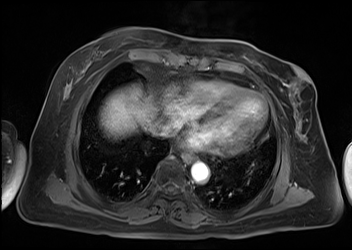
Liver MRI in the hepatobiliary phase after gadoxetic acid: 8 axial slices through the liver, ordered from head to feet.
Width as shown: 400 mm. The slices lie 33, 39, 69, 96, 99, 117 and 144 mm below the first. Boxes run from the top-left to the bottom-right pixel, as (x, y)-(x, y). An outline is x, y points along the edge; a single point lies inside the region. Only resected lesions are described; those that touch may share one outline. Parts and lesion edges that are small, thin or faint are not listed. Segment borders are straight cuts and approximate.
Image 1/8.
Seen here: segments IV and VIII.
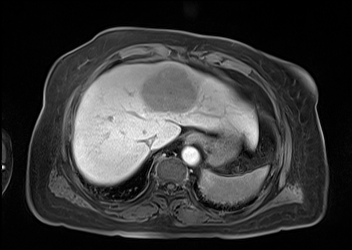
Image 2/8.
Seen here: segments I, II, IV, VII and VIII. Focal liver lesion at (141, 63)-(196, 112), in segment II with extension into segment IV, longest diameter 65 mm here, darker than the surrounding parenchyma.
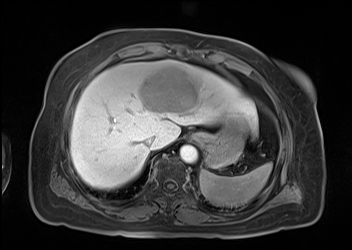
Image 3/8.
Seen here: segments I, II, IV, VII and VIII. Focal liver lesion at (139, 63)-(197, 112), in segment II with extension into segment IV, measuring 68 mm on this slice, darker than the surrounding parenchyma.
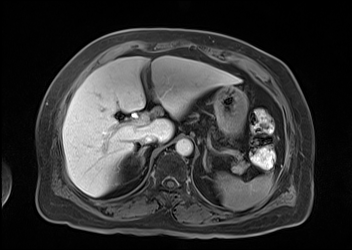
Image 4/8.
Seen here: segments I, III, IV, V and VI.
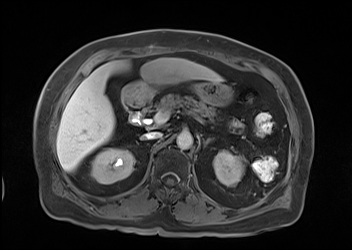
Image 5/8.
Seen here: segments III, IV, V and VI.
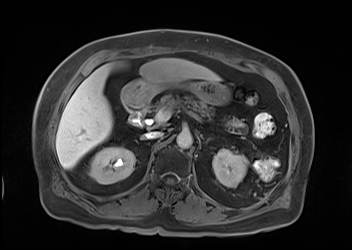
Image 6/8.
Seen here: segments III, V and VI.
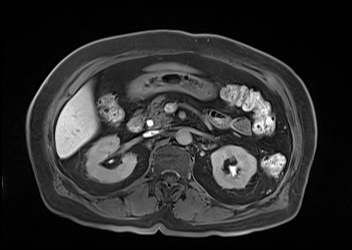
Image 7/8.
Seen here: segments III, V and VI.
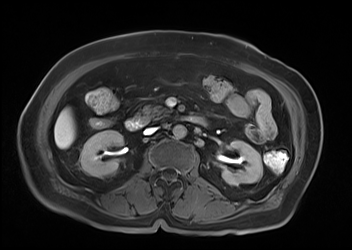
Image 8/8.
Seen here: the liver.
Overall: focal liver lesion in segment II, extending into segment IV, up to 69 mm across; later resected.